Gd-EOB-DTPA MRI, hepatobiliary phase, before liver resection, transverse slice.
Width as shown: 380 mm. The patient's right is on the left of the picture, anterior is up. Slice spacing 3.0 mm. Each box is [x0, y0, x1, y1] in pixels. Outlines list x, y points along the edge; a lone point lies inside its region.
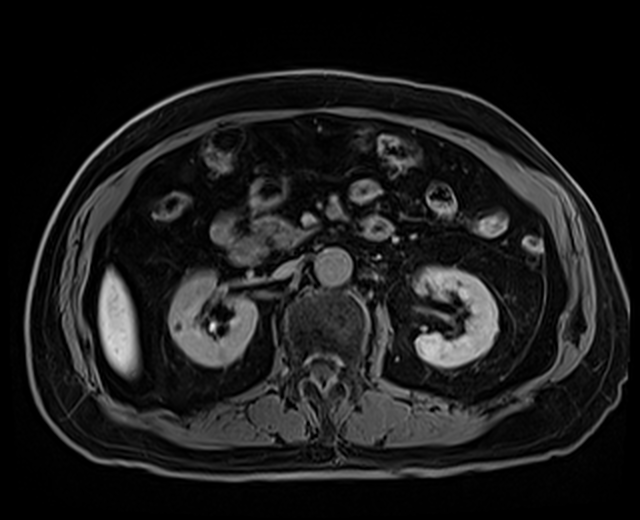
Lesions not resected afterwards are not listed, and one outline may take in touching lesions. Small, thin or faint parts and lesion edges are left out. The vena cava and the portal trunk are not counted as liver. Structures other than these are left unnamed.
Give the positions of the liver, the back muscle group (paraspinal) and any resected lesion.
Liver: outline 108,270 117,270 129,290 139,344 139,371 135,377 120,373 102,347 100,296. The right back muscle group (paraspinal) is seen at outline 264,396 277,396 284,412 293,412 303,400 317,420 317,429 306,429 301,443 270,437 267,445 200,445 184,441 180,435 192,422 214,414 239,412 243,418 244,412. Left back muscle group (paraspinal): outline 366,392 381,392 412,408 420,404 447,404 450,410 457,408 471,412 477,420 477,429 463,439 427,445 386,447 383,441 369,447 352,445 334,425 334,412 346,400 355,406.